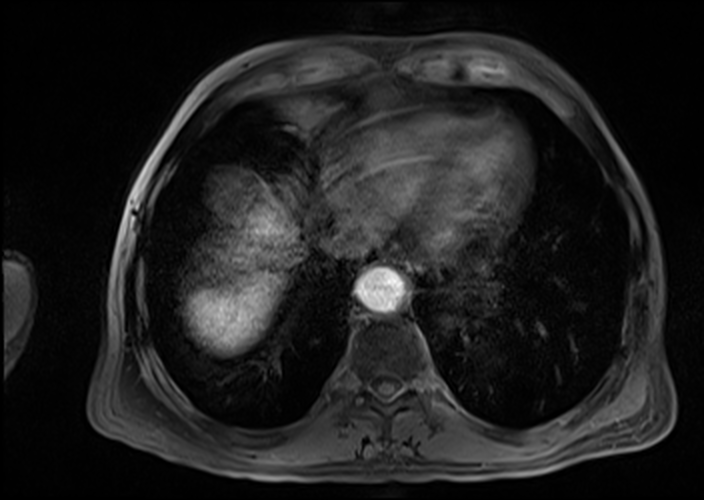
Preoperative liver MRI, hepatobiliary phase (gadoxetate), transverse slice.
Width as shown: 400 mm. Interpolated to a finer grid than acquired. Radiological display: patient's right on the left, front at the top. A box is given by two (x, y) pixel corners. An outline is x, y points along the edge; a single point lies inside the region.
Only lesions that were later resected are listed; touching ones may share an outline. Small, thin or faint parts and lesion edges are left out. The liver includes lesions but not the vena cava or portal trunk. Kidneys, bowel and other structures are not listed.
{"liver": "box (194, 262)-(277, 347) and point (266, 230)"}
No resected lesion lies on this slice.